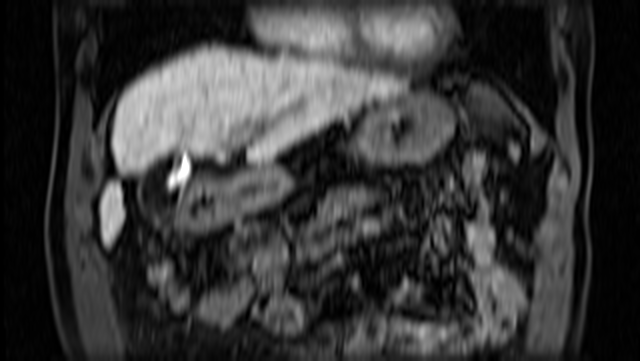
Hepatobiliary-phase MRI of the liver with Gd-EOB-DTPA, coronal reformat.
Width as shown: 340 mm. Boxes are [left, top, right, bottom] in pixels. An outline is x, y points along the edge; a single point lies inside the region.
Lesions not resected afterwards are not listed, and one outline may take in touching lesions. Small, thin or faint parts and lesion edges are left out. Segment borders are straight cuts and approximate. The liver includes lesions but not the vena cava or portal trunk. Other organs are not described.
Anatomy and findings:
- Liver: [100, 181, 123, 242] and [112, 45, 405, 174]